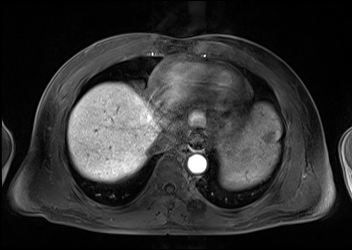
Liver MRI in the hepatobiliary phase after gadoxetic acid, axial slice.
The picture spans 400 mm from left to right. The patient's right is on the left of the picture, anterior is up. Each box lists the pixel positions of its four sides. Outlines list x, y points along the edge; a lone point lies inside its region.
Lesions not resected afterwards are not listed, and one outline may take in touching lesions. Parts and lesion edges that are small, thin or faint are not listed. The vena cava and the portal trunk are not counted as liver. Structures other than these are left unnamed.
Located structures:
- Liver: left=68, top=83, right=156, bottom=181